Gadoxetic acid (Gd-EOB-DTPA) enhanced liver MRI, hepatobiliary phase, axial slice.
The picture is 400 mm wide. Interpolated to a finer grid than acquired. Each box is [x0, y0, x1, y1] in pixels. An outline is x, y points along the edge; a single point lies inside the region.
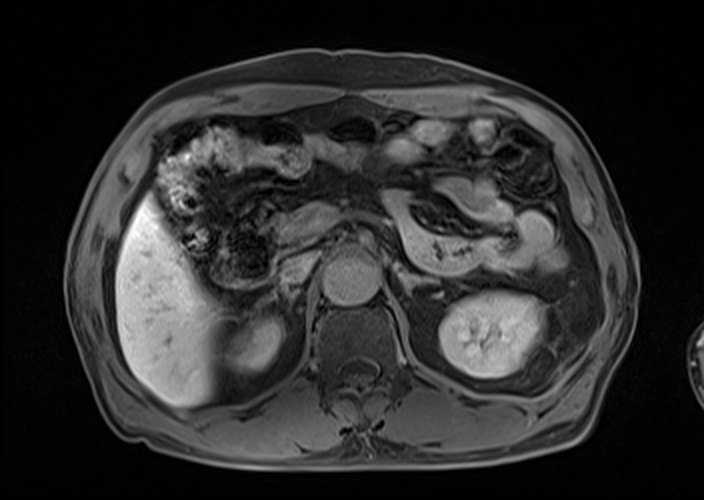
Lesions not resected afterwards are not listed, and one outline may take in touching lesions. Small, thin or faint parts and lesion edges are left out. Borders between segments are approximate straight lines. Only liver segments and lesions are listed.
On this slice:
- Segment 5: [116, 200, 205, 327]
- Segment 6: [118, 308, 209, 405]
No lesion that was later resected is cut by this slice.